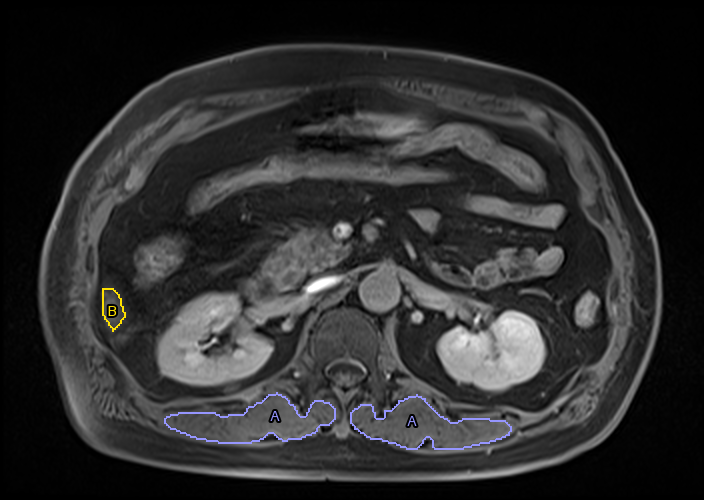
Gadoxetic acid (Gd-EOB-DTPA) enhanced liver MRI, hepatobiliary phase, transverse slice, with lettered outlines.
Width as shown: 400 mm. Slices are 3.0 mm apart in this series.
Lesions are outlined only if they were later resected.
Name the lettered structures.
A: paraspinal musculature
B: liver